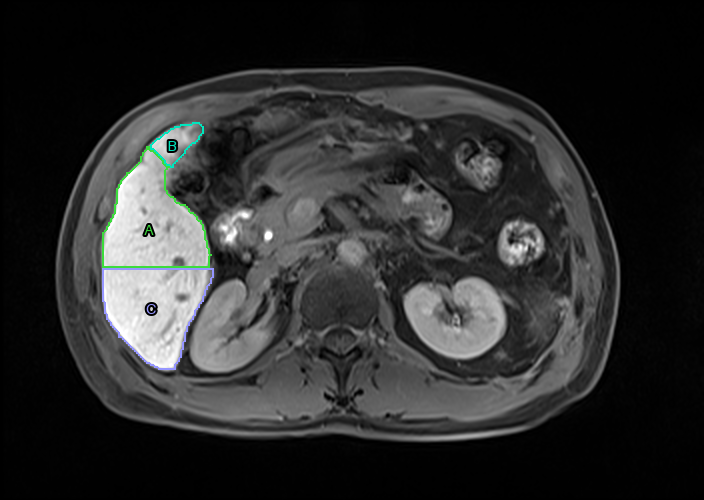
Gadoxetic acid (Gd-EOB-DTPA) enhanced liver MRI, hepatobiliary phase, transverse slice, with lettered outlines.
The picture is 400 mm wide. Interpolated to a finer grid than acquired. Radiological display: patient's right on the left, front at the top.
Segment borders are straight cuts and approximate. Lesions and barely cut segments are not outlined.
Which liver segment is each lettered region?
A: S5
B: S4
C: S6